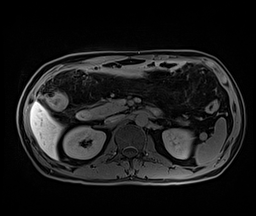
Liver MRI in the hepatobiliary phase after gadoxetic acid, transverse slice.
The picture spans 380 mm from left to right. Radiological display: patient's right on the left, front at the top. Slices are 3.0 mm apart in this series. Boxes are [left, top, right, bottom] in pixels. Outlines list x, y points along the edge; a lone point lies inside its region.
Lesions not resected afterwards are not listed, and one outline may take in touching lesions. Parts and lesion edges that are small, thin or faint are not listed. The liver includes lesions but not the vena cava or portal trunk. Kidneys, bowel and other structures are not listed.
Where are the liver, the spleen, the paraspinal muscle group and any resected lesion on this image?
The liver lies at outline 36,102 47,112 48,115 61,128 55,143 55,151 57,156 56,159 51,157 43,150 33,132 30,116 31,109 34,103. The spleen is seen at outline 220,118 225,119 224,142 217,154 210,161 204,164 199,164 195,157 197,145 204,144 206,141 211,137 215,131 216,121. The right paraspinal muscle group occupies outline 123,161 128,162 128,169 124,171 126,173 125,177 119,177 117,175 116,178 99,178 80,175 74,172 76,169 81,167 95,168 101,163 107,164 114,162 117,166 120,166. The left paraspinal muscle group occupies outline 134,161 141,162 142,164 145,162 160,164 168,169 186,169 189,171 192,171 192,173 178,178 149,178 147,176 140,177 137,175 138,172 134,168.
No resected lesion lies on this slice.